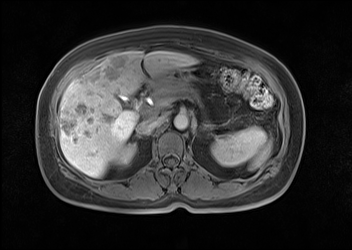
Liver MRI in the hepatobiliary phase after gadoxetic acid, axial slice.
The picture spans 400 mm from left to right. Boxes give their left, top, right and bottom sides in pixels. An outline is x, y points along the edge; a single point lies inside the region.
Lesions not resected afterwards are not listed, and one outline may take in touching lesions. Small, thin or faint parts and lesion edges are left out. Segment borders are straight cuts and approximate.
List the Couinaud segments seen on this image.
Segments 3, 4, 5 and 6.
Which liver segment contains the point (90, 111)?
Segment 5.
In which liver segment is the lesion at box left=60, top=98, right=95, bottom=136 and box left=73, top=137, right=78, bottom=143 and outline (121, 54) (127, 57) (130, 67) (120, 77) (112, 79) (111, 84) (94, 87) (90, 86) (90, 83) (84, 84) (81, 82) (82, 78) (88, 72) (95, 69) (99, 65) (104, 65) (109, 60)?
Segment 5.
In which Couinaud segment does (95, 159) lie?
Segment 6.